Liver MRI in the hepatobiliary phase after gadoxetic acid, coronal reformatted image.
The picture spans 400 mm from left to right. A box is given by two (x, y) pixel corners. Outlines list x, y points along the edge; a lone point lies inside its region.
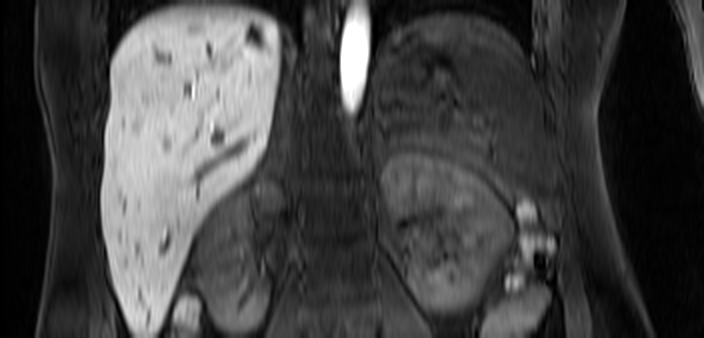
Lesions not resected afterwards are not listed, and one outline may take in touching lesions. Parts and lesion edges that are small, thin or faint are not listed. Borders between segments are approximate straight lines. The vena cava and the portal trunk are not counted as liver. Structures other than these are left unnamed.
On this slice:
- Liver: (100, 0)-(277, 337)
- Spleen: outline (455, 26) (484, 26) (501, 38) (519, 64) (535, 101) (550, 179) (529, 179) (526, 173) (513, 173) (506, 167) (488, 117) (474, 104) (470, 91) (462, 88) (464, 70) (446, 40) (446, 33)
This slice passes through no resected lesion.